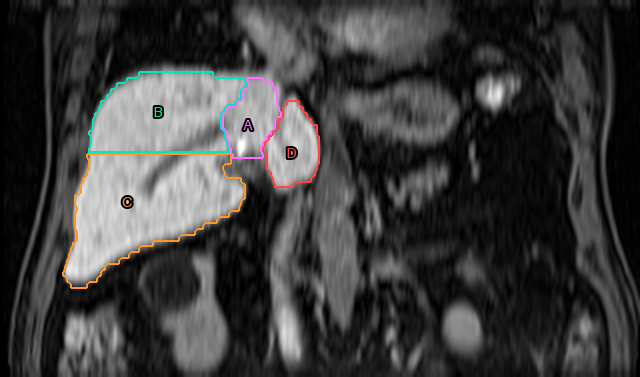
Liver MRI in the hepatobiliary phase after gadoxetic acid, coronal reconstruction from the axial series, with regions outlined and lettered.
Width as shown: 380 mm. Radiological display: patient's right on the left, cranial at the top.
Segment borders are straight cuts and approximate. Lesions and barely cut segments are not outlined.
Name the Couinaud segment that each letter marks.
A: segment IV
B: segment VIII
C: segment V
D: segment I